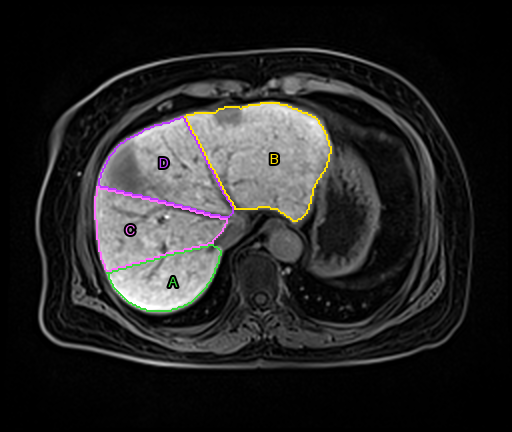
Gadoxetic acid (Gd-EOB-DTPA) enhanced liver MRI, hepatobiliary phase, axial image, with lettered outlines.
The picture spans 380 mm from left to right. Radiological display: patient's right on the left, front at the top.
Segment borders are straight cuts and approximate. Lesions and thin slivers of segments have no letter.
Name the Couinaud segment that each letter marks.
A: segment 7
B: segment 2
C: segment 8
D: segment 4